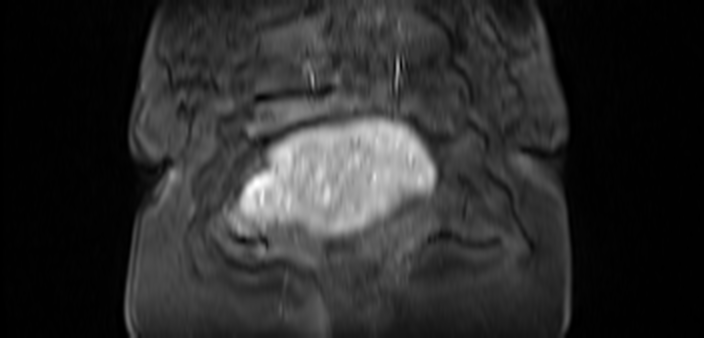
Gadoxetic acid (Gd-EOB-DTPA) enhanced liver MRI, hepatobiliary phase, coronal reformatted image.
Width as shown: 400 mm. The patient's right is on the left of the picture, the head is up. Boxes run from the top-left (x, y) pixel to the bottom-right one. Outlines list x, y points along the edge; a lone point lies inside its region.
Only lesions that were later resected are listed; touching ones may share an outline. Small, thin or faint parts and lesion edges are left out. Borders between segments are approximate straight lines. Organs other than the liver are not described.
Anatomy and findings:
- Couinaud segment II: (375, 135)
- Couinaud segment III: (336, 195)
No resected lesion lies on this slice.